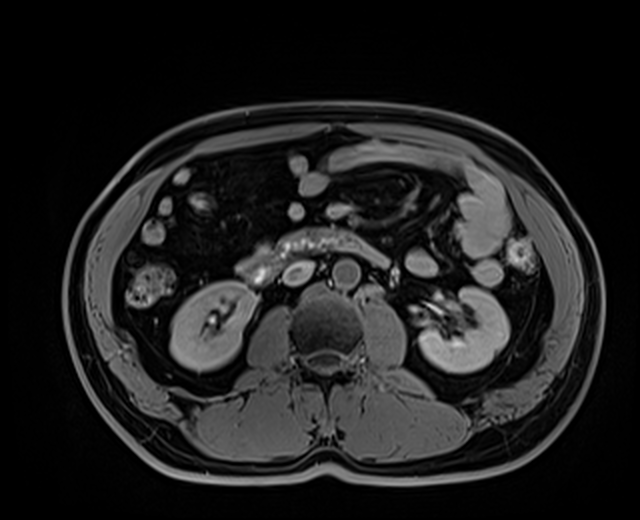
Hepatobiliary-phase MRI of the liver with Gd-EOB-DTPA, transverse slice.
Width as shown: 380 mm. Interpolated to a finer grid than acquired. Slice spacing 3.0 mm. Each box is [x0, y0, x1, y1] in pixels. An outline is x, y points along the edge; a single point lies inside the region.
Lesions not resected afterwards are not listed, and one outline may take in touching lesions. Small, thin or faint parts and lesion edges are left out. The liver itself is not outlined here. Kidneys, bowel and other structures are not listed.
{"right paraspinal muscle group (erector spinae)": "outline 270,386 285,386 290,392 309,390 315,396 319,421 311,416 313,427 303,432 311,438 305,449 269,457 232,457 210,449 200,439 198,420 202,412 240,398 247,400 250,394", "left paraspinal muscle group (erector spinae)": "outline 364,382 373,382 386,392 397,392 412,400 445,404 463,416 463,435 455,443 419,457 374,457 352,453 344,445 346,434 336,425 334,394 340,386 351,390"}